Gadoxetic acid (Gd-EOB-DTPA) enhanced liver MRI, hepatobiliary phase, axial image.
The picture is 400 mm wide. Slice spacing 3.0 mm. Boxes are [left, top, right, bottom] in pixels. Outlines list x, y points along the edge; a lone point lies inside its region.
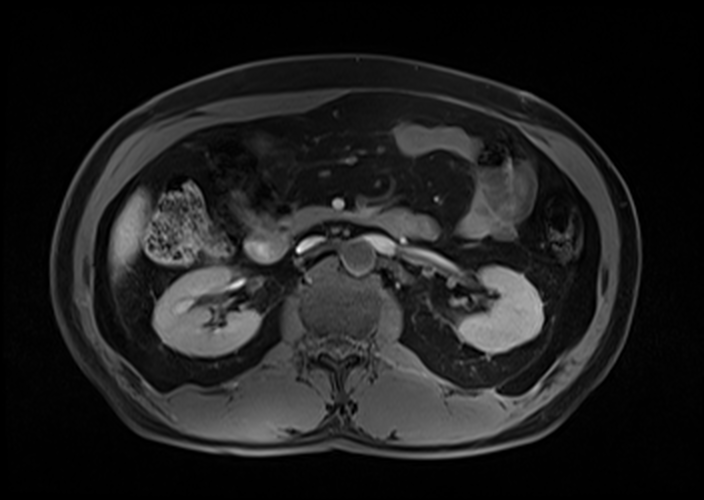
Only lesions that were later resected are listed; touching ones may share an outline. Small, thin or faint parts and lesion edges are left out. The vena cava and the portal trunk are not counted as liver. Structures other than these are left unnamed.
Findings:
- Liver: outline 136,188 145,188 147,190 149,196 147,221 143,226 137,247 131,256 131,263 121,272 119,277 112,277 112,266 110,265 112,224 120,210 132,197
- Right paraspinal muscle group (erector spinae): outline 262,370 293,370 298,378 314,370 325,372 331,398 327,413 313,427 292,431 289,437 208,433 180,423 170,413 170,404 178,398 229,398 252,374
- Left paraspinal muscle group (erector spinae): outline 354,368 367,370 372,376 384,370 417,372 437,382 446,396 481,396 497,402 503,408 503,417 485,429 443,439 410,441 395,433 380,437 354,421 358,406 346,387
No resected lesion lies on this slice.